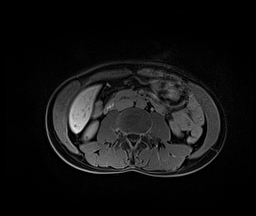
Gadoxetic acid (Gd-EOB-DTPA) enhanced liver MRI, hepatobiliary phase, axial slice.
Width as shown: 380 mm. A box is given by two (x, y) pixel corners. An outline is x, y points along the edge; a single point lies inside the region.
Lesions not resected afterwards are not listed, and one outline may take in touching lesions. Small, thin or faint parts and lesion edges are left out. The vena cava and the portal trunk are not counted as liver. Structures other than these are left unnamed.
Liver: outline (94, 86) (98, 86) (99, 87) (93, 98) (89, 117) (82, 128) (79, 131) (75, 132) (70, 125) (70, 112) (72, 105) (80, 93). The right back muscle group (paraspinal) occupies outline (105, 146) (115, 151) (120, 148) (124, 150) (126, 149) (126, 160) (128, 160) (129, 163) (124, 167) (113, 167) (111, 165) (102, 166) (98, 164) (94, 165) (86, 159) (85, 154) (87, 152) (93, 152) (97, 155) (99, 151). Left back muscle group (paraspinal): outline (143, 147) (145, 149) (146, 152) (155, 149) (158, 153) (162, 151) (171, 156) (183, 156) (184, 158) (177, 166) (170, 170) (168, 168) (151, 169) (147, 167) (143, 167) (141, 166) (140, 160) (140, 156) (142, 153) (139, 151).